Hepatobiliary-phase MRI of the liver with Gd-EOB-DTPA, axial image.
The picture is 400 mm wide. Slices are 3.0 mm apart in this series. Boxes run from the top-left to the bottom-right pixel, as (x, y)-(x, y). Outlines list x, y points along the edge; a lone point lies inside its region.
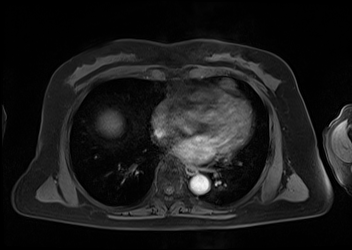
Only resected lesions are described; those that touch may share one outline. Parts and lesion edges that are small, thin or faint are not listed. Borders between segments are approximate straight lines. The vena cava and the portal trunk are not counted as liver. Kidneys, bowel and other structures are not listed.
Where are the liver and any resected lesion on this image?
The liver is seen at (110, 125).